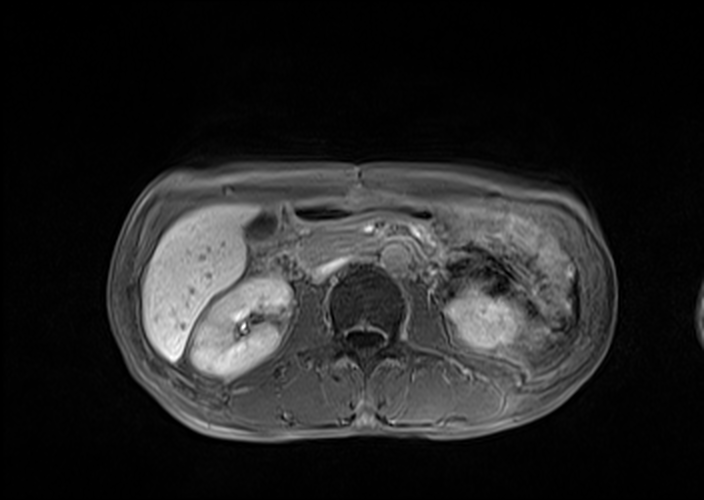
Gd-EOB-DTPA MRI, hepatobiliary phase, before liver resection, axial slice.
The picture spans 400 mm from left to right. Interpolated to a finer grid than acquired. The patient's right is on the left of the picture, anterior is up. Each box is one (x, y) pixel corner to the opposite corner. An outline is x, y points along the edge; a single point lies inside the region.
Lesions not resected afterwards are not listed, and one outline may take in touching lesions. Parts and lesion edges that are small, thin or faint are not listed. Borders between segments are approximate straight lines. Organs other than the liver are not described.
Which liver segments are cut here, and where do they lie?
Segment 5 lies at (142, 204) to (253, 321). Segment 6 lies at outline 198,308 203,309 191,328 183,355 179,361 170,363 152,347 146,337 144,322.
No resected lesion lies on this slice.